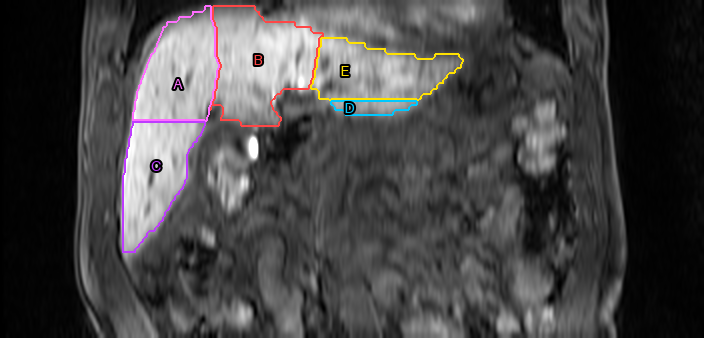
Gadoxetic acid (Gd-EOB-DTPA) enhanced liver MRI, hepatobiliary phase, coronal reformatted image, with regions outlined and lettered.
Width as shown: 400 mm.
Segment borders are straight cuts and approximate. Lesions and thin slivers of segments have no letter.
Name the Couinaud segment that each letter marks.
A: segment VIII (right anterior section, superior)
B: segment IV (left medial section)
C: segment V (right anterior section, inferior)
D: segment III (left lateral section, inferior)
E: segment II (left lateral section, superior)